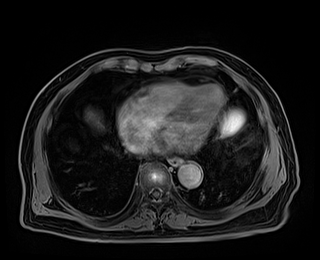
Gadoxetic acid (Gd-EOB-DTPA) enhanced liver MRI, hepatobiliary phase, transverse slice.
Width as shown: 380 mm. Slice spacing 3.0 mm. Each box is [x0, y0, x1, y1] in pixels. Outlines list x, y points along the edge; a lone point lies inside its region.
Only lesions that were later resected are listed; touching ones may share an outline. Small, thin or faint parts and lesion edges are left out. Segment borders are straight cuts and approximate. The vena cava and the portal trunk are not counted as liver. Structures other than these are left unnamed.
{"liver": "outline 233,108 243,110 245,113 245,120 234,133 228,136 223,136 220,132 221,123 226,113"}